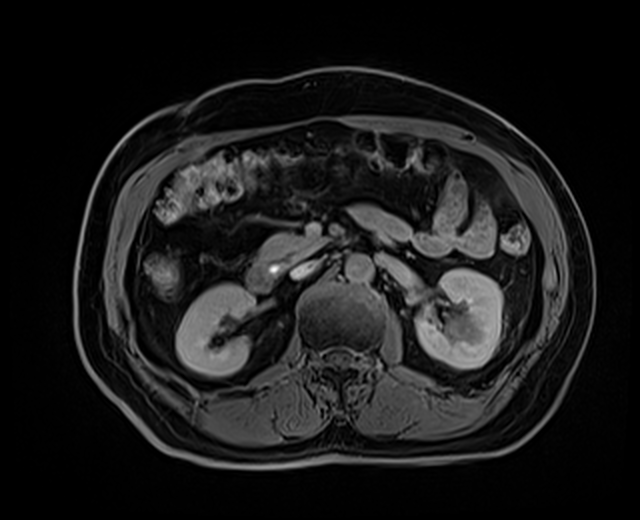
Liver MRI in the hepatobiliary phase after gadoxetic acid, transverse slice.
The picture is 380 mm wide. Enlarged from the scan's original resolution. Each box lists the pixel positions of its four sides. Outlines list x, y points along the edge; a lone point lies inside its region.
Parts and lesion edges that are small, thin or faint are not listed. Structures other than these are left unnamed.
On this slice:
- Right paraspinal muscle group: left=208, top=382, right=335, bottom=445
- Left paraspinal muscle group: left=346, top=380, right=481, bottom=437